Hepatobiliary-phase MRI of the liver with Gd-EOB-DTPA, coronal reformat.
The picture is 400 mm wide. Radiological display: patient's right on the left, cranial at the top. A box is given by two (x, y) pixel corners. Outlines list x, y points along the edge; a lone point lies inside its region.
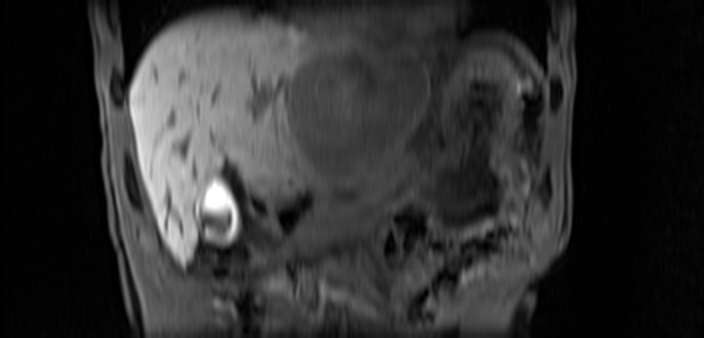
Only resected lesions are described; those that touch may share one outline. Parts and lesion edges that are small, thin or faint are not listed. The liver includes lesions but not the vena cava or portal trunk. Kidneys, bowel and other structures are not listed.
{"liver": "(128, 11)-(431, 267)", "hepatic lesion": "(280, 42)-(431, 179); longest diameter 93 mm here; hypointense relative to the liver"}